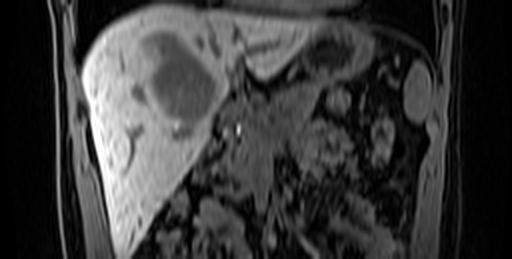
Hepatobiliary-phase MRI of the liver with Gd-EOB-DTPA, coronal reconstruction from the axial series.
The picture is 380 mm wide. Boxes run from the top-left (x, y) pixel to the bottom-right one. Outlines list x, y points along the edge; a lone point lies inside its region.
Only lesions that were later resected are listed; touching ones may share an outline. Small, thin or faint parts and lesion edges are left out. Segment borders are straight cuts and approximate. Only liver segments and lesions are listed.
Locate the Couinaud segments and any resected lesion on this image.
Segment 2 occupies (242, 12) to (329, 60). Segment 3 occupies (246, 61) to (285, 79). Segment 4 is seen at outline 210,8 241,9 243,56 240,56 225,74 221,88 216,67 218,61 214,55 216,49 212,43. Segment 5: (90, 109) to (211, 258). Segment 8 lies at (82, 0) to (221, 109). Lesion: (150, 53) to (215, 124), located in segment 8, extending into segment 5, measuring 61 mm on this slice, darker than the surrounding parenchyma.